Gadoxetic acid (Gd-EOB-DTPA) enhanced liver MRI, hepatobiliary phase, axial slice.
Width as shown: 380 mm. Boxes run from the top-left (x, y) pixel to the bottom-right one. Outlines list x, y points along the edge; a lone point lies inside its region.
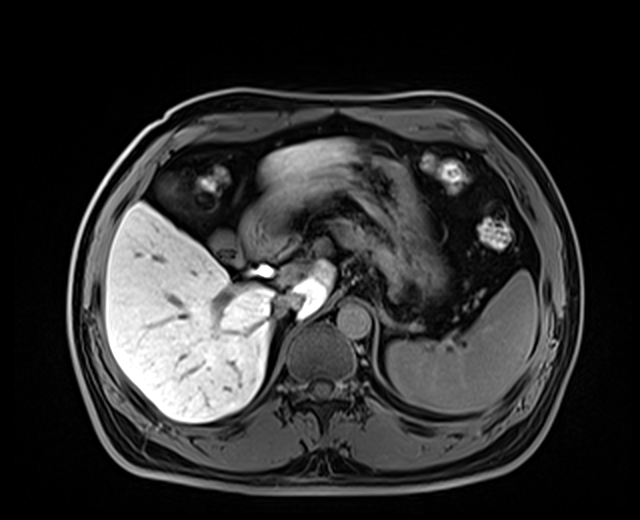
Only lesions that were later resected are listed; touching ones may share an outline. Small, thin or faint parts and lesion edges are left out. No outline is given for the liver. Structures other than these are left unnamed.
{"spleen": "outline 518,272 525,272 531,280 533,341 513,381 495,399 467,409 440,409 410,399 392,381 388,369 388,352 392,346 419,344 434,352 461,350 482,325 498,294"}